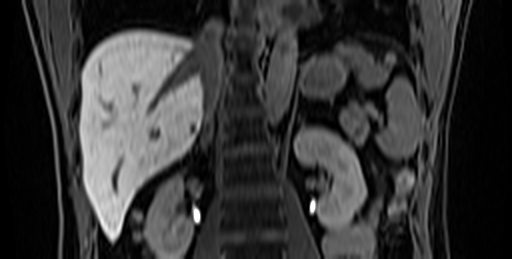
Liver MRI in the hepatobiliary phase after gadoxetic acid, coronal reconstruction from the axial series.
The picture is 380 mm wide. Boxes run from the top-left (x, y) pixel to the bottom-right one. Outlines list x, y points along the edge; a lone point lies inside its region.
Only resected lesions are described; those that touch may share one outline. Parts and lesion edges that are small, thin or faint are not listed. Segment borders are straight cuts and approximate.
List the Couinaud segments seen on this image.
Segments VI and VII.
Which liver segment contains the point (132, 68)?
Segment VII.